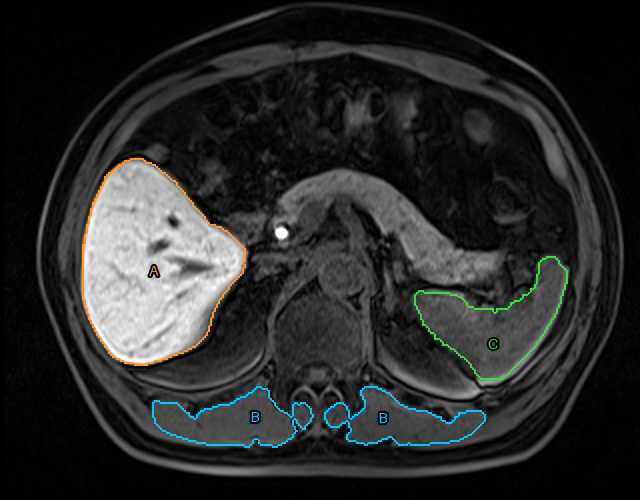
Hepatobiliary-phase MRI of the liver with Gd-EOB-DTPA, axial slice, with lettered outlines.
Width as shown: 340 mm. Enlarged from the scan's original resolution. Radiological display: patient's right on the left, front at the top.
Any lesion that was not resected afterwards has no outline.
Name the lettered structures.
A: liver
B: paraspinal muscle group
C: spleen